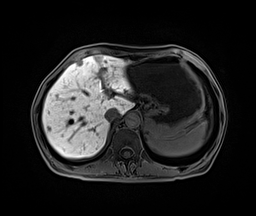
Gd-EOB-DTPA MRI, hepatobiliary phase, before liver resection, axial image.
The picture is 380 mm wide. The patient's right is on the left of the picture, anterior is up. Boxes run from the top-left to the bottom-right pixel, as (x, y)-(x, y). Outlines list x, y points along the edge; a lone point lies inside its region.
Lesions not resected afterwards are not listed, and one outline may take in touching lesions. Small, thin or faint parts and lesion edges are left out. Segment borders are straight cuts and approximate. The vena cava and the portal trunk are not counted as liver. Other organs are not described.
{"liver": "(43, 55)-(135, 157)", "spleen": "outline (203, 121) (206, 122) (206, 128) (204, 131) (203, 137) (199, 145) (191, 151) (184, 153) (161, 153) (151, 146) (148, 142) (148, 137) (161, 141) (173, 141) (176, 139) (182, 138) (190, 131) (201, 124)"}
No resected lesion lies on this slice.